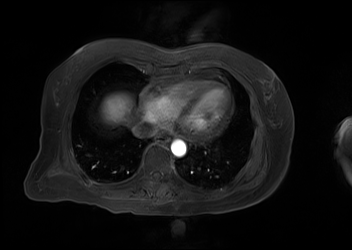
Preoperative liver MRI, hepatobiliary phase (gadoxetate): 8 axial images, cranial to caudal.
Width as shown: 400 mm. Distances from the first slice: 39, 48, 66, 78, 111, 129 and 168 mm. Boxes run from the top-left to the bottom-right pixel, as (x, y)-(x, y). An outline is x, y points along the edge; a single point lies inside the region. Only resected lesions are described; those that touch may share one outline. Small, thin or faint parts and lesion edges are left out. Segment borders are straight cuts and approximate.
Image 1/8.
Cuts segments IV and VIII.
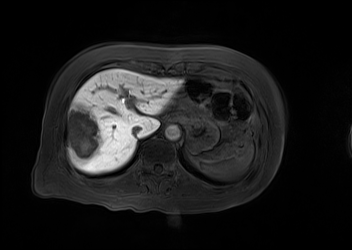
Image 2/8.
Cuts the liver. Lesion at (68, 110)-(100, 158), measuring 58 mm on this slice, darker than the surrounding parenchyma.
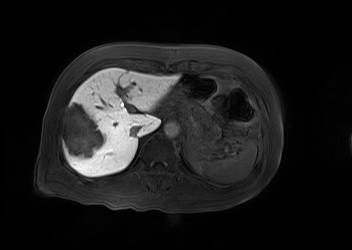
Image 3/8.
Cuts the liver. Lesion at (63, 102)-(105, 157), longest diameter 66 mm here, hypointense to the surrounding liver.
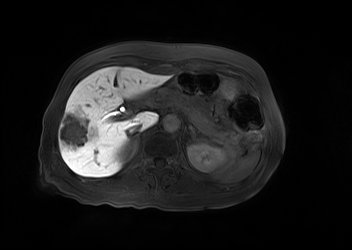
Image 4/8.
Cuts the liver. Lesion at (60, 114)-(89, 148), 41 mm across on this slice, darker than the surrounding parenchyma.
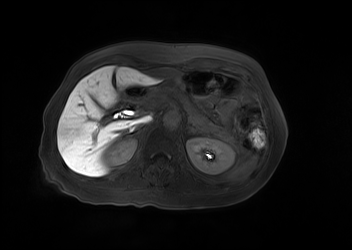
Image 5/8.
Cuts the liver.
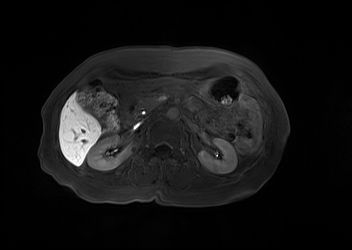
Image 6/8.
Cuts the liver.
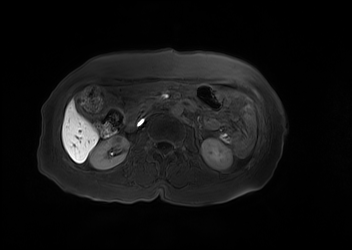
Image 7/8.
Cuts the liver.
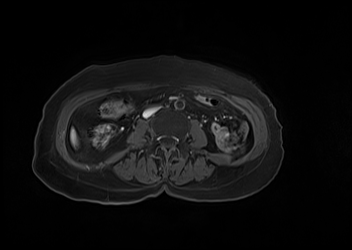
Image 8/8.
Cuts the liver.
Overall: lesion, up to 66 mm across; later resected. Pathology after resection: hepatic metastasis.